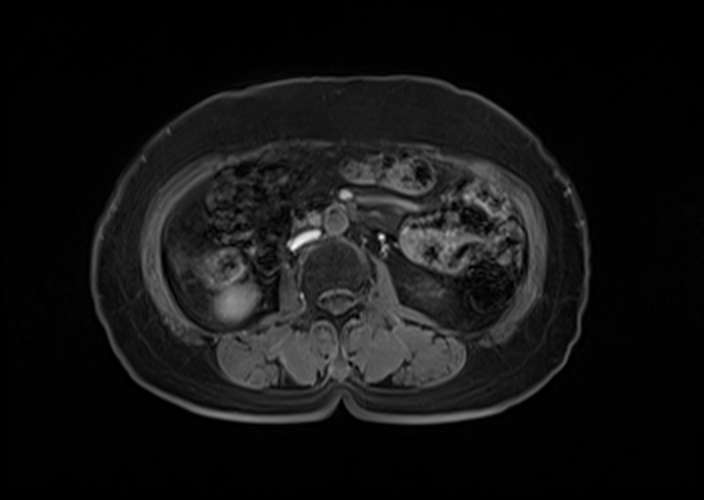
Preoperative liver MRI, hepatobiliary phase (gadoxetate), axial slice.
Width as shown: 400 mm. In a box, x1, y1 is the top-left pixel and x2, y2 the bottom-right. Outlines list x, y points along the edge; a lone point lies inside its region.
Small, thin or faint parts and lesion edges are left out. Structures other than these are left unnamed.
{"right paraspinal musculature": "x1=220 y1=328 x2=331 y2=385", "left paraspinal musculature": "x1=348 y1=320 x2=461 y2=385"}